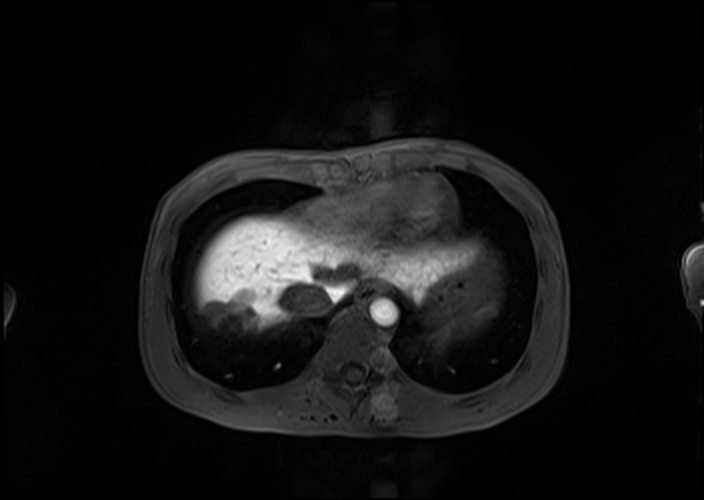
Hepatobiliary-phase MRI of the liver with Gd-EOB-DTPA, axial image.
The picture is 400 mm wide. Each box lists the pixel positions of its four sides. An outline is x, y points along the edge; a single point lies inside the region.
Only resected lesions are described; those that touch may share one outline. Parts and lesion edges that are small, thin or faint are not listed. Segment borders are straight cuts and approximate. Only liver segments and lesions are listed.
Segment 1: left=324, top=282, right=351, bottom=301. Segment 2: outline (466, 238) (479, 238) (483, 244) (481, 251) (455, 271) (428, 285) (417, 301) (375, 277) (344, 281) (350, 244) (384, 250) (417, 250). Segment 4: outline (278, 218) (295, 220) (314, 232) (335, 236) (342, 242) (349, 244) (349, 257) (347, 258) (343, 281) (339, 283) (322, 283) (319, 279) (316, 279). Segment 7 occupies left=198, top=296, right=287, bottom=337. Segment 8 occupies outline (250, 214) (275, 214) (317, 281) (288, 287) (283, 297) (200, 295) (198, 270) (206, 252) (232, 222). The lesion lies at left=198, top=286, right=257, bottom=337, in segment 7, longest diameter 36 mm here, darker than the surrounding parenchyma.